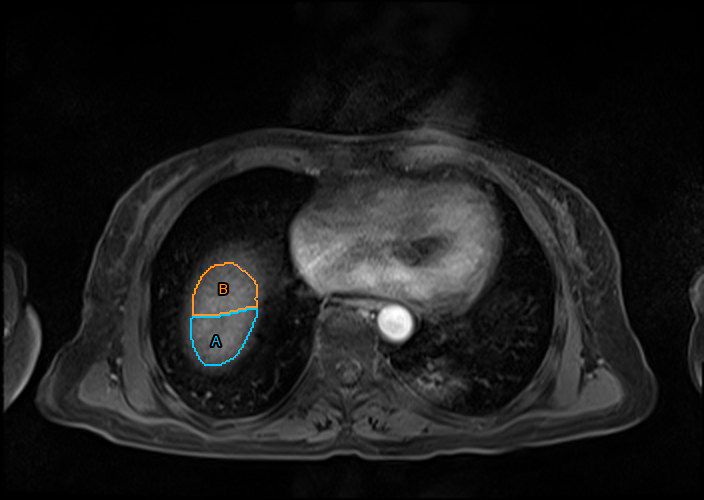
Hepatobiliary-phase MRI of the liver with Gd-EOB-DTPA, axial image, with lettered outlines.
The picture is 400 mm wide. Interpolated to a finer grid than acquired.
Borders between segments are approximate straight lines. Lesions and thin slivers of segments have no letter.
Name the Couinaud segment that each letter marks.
A: Couinaud segment VII
B: Couinaud segment VIII